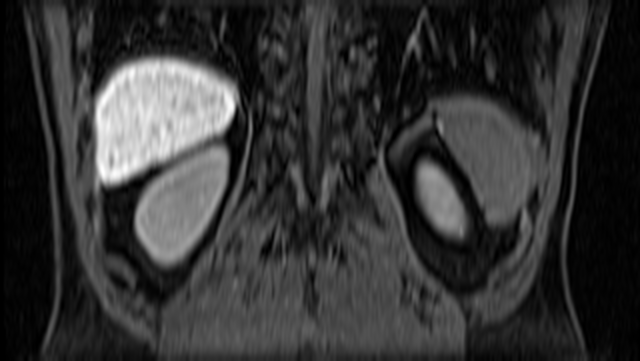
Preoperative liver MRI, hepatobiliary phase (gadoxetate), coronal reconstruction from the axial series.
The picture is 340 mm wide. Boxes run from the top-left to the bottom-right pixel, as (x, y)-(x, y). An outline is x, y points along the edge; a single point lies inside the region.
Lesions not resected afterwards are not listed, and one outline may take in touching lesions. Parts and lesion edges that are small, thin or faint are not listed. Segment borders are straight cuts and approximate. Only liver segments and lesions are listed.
{"segment 6": "(96, 113)-(231, 185)", "segment 7": "(96, 56)-(233, 112)"}